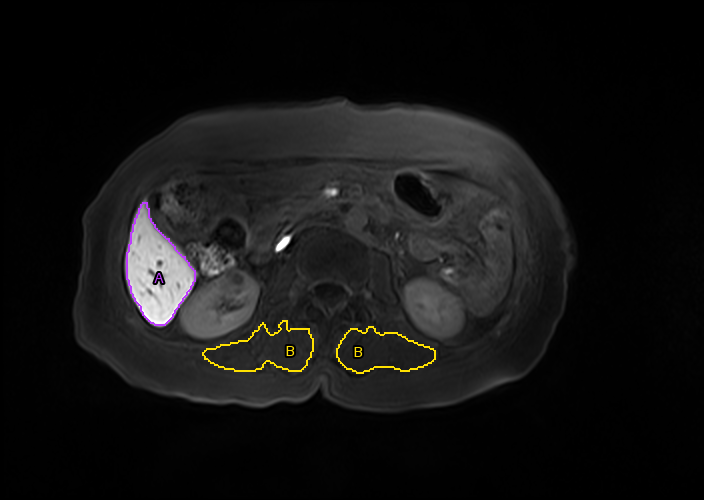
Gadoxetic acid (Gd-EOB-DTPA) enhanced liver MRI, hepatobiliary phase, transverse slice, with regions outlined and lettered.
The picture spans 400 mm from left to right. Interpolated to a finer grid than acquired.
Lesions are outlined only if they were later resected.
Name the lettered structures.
A: liver
B: back muscle group (paraspinal)